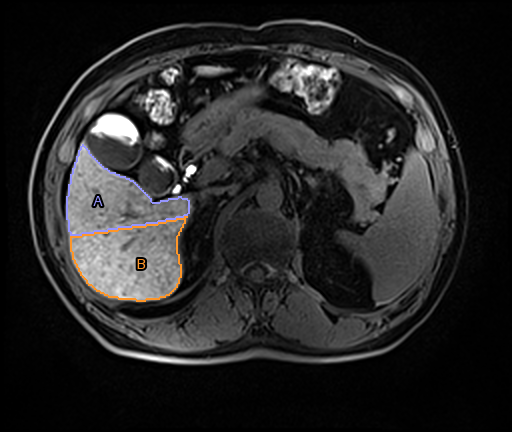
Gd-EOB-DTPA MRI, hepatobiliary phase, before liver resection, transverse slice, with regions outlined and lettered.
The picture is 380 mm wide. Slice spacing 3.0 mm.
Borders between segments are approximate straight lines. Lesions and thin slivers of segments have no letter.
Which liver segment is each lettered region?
A: segment 5
B: segment 6